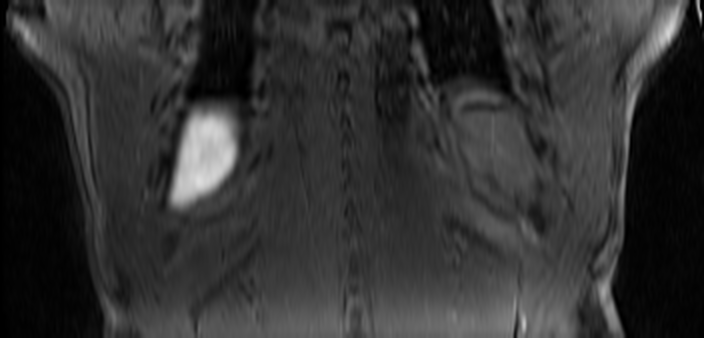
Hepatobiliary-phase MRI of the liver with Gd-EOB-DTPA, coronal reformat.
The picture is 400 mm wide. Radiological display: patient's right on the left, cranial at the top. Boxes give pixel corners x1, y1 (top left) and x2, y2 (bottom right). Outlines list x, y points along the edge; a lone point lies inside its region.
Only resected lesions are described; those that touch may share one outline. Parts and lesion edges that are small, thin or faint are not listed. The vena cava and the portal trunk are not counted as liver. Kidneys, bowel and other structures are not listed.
{"liver": "outline 195,116 223,117 235,149 233,162 212,189 205,189 203,194 195,194 192,200 177,205 172,199 176,170 182,143", "spleen": "outline 499,121 512,121 515,128 515,146 513,151 515,153 523,154 523,157 517,157 515,159 515,172 512,168 509,168 506,163 503,163 500,157 494,157 494,154 498,151 496,128"}
This slice passes through no resected lesion.